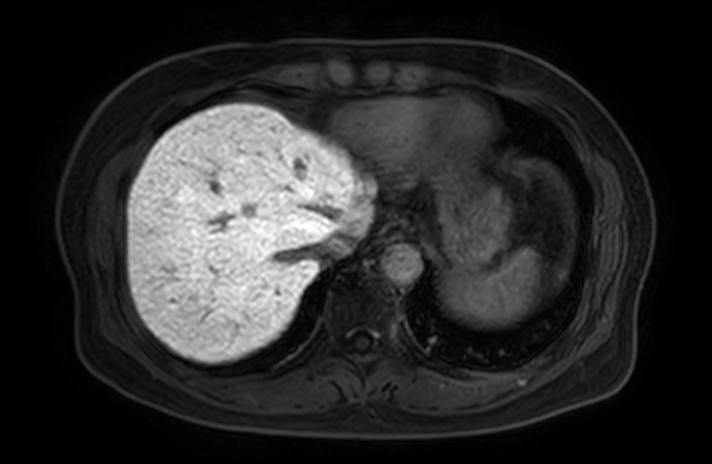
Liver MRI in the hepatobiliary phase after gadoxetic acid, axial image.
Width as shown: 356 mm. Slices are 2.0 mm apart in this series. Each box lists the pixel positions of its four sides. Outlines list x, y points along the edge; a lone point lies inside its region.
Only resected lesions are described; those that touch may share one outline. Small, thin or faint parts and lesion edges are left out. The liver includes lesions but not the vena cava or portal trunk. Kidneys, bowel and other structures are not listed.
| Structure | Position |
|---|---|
| liver | left=128, top=104, right=371, bottom=361 |
| spleen | left=442, top=250, right=539, bottom=323 |